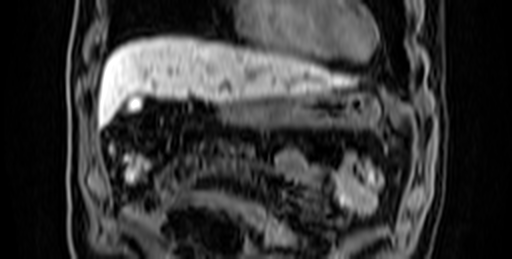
Hepatobiliary-phase MRI of the liver with Gd-EOB-DTPA, coronal reformat.
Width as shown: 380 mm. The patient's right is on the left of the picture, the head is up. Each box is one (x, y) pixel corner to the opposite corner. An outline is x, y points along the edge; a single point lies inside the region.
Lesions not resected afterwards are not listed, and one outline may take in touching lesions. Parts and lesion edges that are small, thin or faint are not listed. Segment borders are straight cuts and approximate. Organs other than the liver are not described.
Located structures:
- Segment II: outline 203,40 216,40 219,45 229,45 231,49 263,49 265,53 289,53 291,57 301,57 303,61 321,65 329,73 340,73 351,80 323,80 320,76 200,76
- Segment III: outline 200,77 320,77 323,81 351,83 344,88 329,88 326,92 303,92 300,96 261,96 258,100 231,100 229,104 224,104 222,100 205,100 202,96 194,96
- Segment IV: outline 155,36 192,36 201,41 199,79 193,96 185,96 182,100 159,100 150,92 135,92 125,96 109,117 100,94 104,69 112,53 131,40 153,40
No lesion that was later resected is cut by this slice.